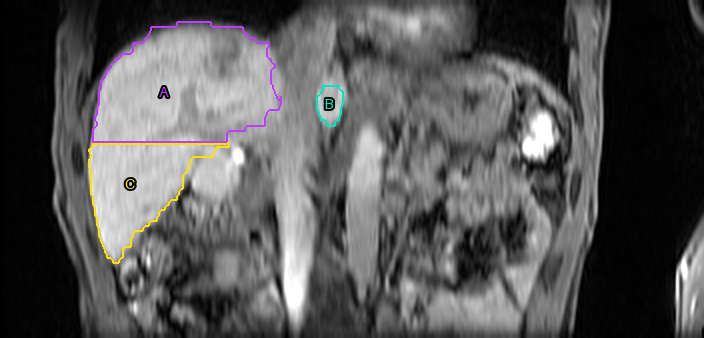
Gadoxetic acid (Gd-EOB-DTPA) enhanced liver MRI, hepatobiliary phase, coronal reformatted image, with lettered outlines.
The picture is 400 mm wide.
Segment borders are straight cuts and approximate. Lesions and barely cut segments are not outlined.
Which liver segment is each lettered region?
A: segment VIII
B: segment I
C: segment V